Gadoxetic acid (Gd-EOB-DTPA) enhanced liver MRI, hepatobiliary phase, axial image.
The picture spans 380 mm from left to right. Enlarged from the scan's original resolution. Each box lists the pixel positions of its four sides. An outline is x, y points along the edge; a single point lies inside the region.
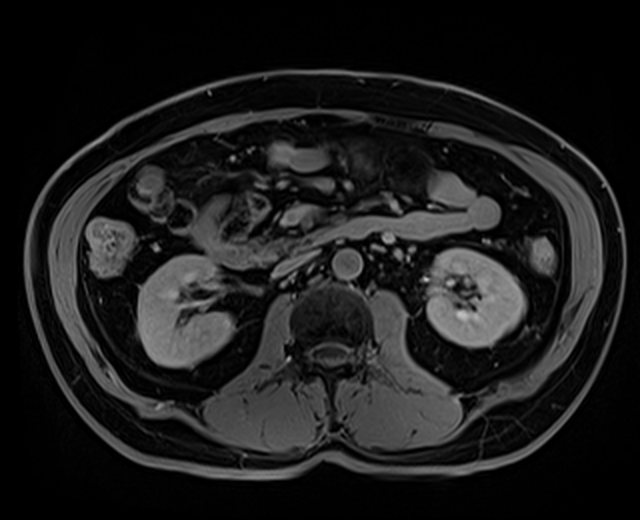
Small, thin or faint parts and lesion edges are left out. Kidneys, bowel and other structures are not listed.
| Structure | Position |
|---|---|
| right paraspinal muscle group | outline (282, 382) (289, 382) (292, 392) (298, 386) (309, 386) (314, 382) (321, 382) (323, 386) (323, 417) (309, 445) (254, 449) (224, 437) (208, 425) (204, 412) (212, 400) (257, 392) (270, 384) |
| left paraspinal muscle group | outline (340, 380) (353, 380) (360, 386) (383, 384) (404, 394) (453, 398) (459, 404) (461, 417) (445, 437) (429, 445) (393, 449) (362, 445) (354, 439) (350, 428) (336, 419) (334, 396) |